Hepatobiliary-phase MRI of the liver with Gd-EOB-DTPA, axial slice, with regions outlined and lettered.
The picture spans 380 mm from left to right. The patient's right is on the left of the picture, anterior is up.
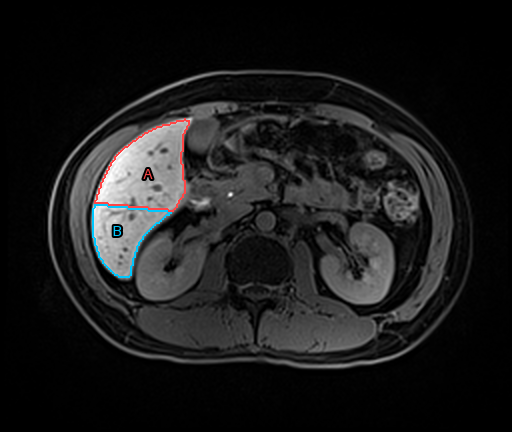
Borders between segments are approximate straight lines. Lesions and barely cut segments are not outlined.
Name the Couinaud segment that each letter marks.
A: Couinaud segment V
B: Couinaud segment VI